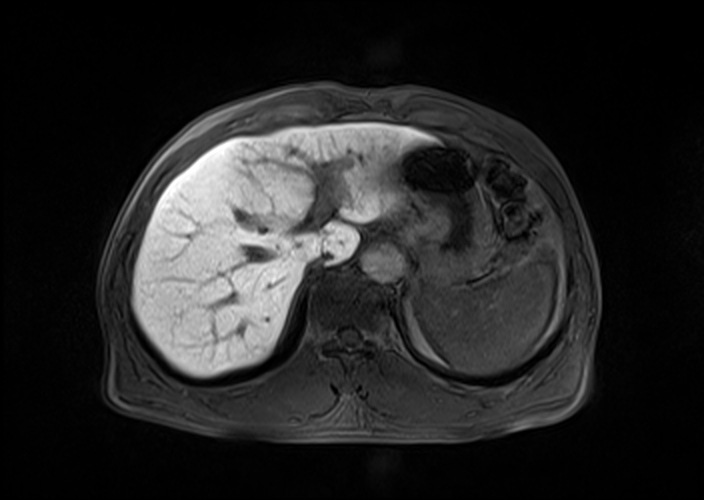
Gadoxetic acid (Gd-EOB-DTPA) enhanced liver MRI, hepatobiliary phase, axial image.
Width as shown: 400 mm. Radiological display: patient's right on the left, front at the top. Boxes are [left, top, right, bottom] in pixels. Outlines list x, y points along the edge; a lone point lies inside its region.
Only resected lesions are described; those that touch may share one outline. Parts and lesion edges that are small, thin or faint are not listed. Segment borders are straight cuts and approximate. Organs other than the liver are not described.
Segment 1: [304, 220, 359, 263]. Segment 3 lies at outline 356,122 417,126 418,130 435,136 435,143 410,147 409,151 384,161 377,168 375,181 384,194 391,196 393,205 369,221 350,221 338,213 332,193 332,162 312,159 298,125. Segment 4 lies at outline 294,124 299,126 313,160 295,167 311,178 313,199 307,215 297,225 286,225 202,152 234,136 263,136. Segment 7 lies at [130, 246, 307, 375]. Segment 8 occupies outline 200,156 223,170 252,198 257,198 294,234 305,234 303,245 309,259 142,245 146,226 162,190 182,168 193,164.
This slice passes through no resected lesion.